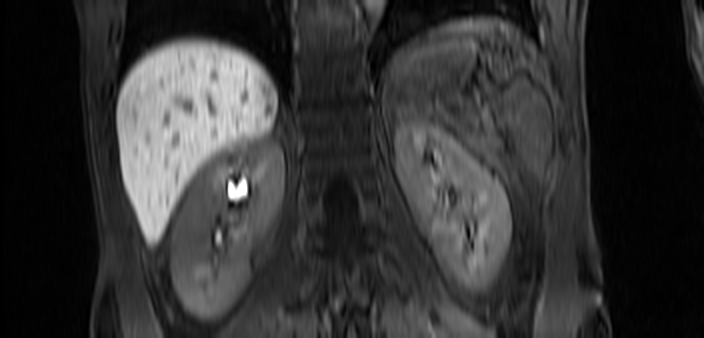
Liver MRI in the hepatobiliary phase after gadoxetic acid, coronal reformat.
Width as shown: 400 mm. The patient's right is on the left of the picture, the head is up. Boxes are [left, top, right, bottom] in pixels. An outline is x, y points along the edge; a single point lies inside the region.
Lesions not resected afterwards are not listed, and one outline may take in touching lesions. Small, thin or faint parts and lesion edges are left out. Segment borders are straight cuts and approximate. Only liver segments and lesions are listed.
Couinaud segment VI lies at (159, 150). Couinaud segment VII lies at (190, 75).